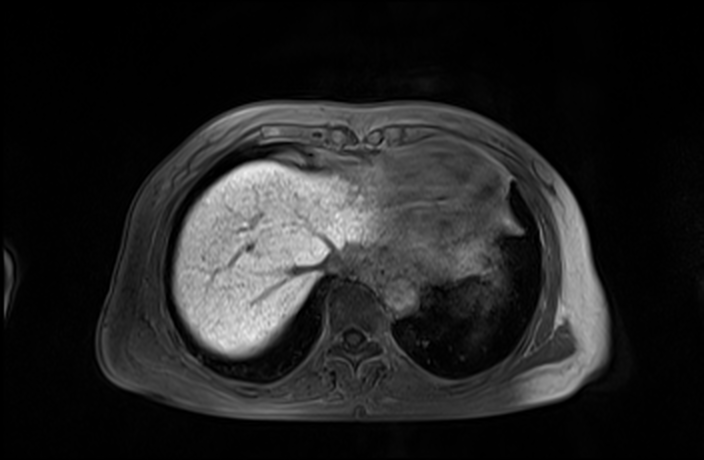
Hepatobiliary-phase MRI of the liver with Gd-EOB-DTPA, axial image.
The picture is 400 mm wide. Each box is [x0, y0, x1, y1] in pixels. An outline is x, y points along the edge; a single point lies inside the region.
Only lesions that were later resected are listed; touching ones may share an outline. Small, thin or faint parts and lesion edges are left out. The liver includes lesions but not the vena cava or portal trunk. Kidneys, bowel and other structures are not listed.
The liver occupies outline 254,160 273,160 312,174 337,174 352,194 379,210 381,225 371,239 332,241 313,266 317,277 305,297 279,329 263,345 251,351 228,353 204,341 190,327 176,297 176,258 186,222 198,198 218,178.
No resected lesion lies on this slice.